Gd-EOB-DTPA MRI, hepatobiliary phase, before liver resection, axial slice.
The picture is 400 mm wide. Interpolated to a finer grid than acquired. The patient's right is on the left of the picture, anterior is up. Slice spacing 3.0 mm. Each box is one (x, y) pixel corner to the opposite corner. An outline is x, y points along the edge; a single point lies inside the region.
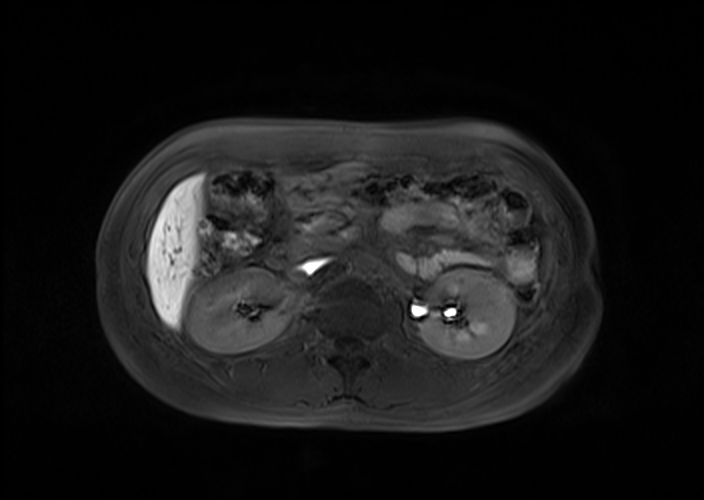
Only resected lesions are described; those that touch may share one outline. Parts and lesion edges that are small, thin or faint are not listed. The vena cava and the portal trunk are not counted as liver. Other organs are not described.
The liver lies at (148, 172) to (205, 329). Right paraspinal musculature: (298, 379). The left paraspinal musculature lies at (401, 381).
No resected lesion lies on this slice.